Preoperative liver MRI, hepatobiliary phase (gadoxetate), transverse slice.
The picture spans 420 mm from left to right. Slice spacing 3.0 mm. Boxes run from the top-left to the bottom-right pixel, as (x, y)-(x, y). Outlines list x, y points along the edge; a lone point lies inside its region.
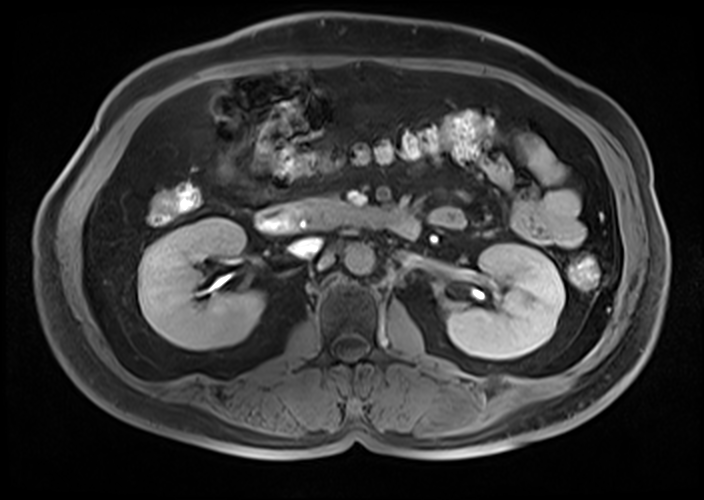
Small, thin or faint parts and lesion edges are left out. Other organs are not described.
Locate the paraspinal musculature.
The right paraspinal musculature occupies outline (310, 370) (317, 370) (324, 380) (329, 380) (333, 372) (347, 384) (347, 391) (337, 404) (339, 421) (335, 429) (274, 435) (258, 431) (228, 413) (226, 404) (234, 392) (248, 386) (265, 388) (286, 376). The left paraspinal musculature occupies outline (392, 366) (405, 366) (418, 376) (435, 380) (442, 386) (465, 384) (485, 394) (487, 415) (469, 429) (443, 435) (378, 429) (372, 421) (372, 404) (362, 395) (360, 382) (370, 372) (374, 376) (385, 376).